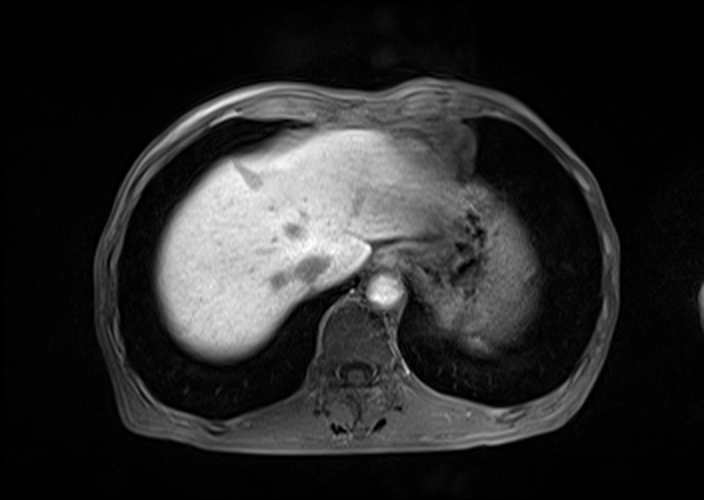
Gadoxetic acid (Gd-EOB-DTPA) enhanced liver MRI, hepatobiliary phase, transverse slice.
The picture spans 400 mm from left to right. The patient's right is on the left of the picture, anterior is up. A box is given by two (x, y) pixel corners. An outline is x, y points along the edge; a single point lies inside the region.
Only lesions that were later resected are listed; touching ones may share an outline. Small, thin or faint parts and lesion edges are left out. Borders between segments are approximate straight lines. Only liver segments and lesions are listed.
On this slice:
- Couinaud segment I: outline (332, 236) (355, 236) (371, 246) (371, 253) (349, 277) (318, 291) (314, 289) (316, 278) (326, 271) (328, 262) (316, 252) (320, 251) (322, 242)
- Couinaud segment II: outline (356, 130) (373, 130) (391, 138) (411, 166) (423, 186) (425, 231) (387, 239) (346, 235)
- Couinaud segment IV: outline (334, 130) (355, 130) (347, 225) (345, 235) (328, 237) (314, 253) (232, 162) (297, 146)
- Couinaud segment VII: outline (290, 278) (305, 284) (307, 297) (289, 310) (275, 333) (255, 355) (237, 363) (218, 365) (190, 355) (162, 325) (166, 320)
- Couinaud segment VIII: outline (224, 164) (233, 164) (315, 255) (302, 259) (291, 270) (289, 279) (162, 321) (152, 293) (152, 268) (160, 236) (186, 194) (203, 182) (212, 170)
This slice passes through no resected lesion.